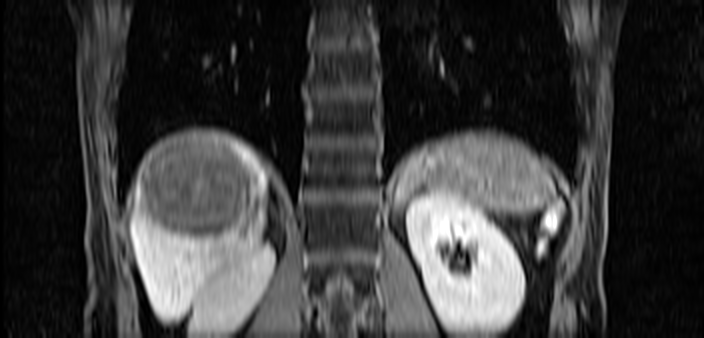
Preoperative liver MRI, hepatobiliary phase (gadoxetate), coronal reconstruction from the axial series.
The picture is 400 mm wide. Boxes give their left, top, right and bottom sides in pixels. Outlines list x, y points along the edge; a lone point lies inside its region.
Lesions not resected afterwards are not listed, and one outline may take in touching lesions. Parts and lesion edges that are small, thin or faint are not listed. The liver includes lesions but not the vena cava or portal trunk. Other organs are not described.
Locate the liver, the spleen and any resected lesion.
The liver is seen at outline (179, 132) (224, 132) (227, 137) (234, 137) (237, 143) (249, 143) (249, 151) (267, 180) (263, 186) (265, 220) (253, 252) (243, 252) (240, 258) (221, 263) (212, 274) (205, 276) (183, 315) (174, 321) (163, 321) (156, 315) (142, 278) (132, 236) (132, 217) (144, 159) (165, 137) (176, 137). Spleen: outline (453, 137) (500, 137) (503, 143) (519, 143) (537, 159) (539, 167) (551, 180) (543, 199) (530, 210) (511, 210) (512, 202) (497, 200) (486, 184) (441, 184) (428, 167) (428, 159). Lesion: outline (169, 137) (249, 143) (237, 151) (257, 159) (259, 167) (251, 172) (261, 175) (253, 180) (261, 186) (255, 191) (261, 199) (243, 207) (224, 237) (189, 237) (186, 231) (163, 231) (150, 220) (140, 188) (142, 165), longest diameter 71 mm here, hypointense relative to the liver.